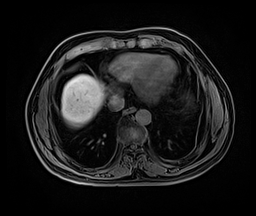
Preoperative liver MRI, hepatobiliary phase (gadoxetate): 6 axial images, cranial to caudal.
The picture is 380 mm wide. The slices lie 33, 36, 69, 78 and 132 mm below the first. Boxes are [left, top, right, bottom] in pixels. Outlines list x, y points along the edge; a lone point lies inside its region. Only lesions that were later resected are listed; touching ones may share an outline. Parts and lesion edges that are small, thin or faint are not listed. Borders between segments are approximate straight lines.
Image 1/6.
Seen here: segments IV, VII and VIII.
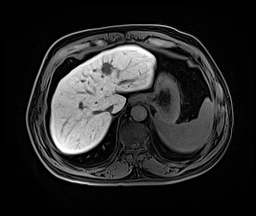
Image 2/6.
Seen here: segments I, II, IV, VII and VIII. Focal liver lesion at [101, 63, 113, 75], in segment II, longest diameter 20 mm here, darker than the surrounding parenchyma.
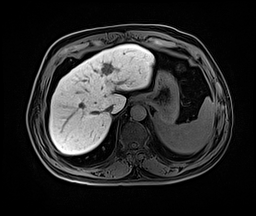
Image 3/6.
Seen here: segments I, II, IV, VII and VIII. Focal liver lesion at [101, 63, 113, 75], in segment II, longest diameter 21 mm here, hypointense relative to the liver.
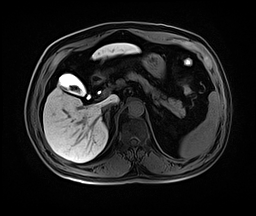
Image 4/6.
Seen here: segments I, III, V and VI.
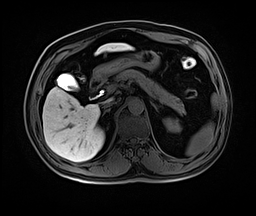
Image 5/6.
Seen here: segments III, V and VI.
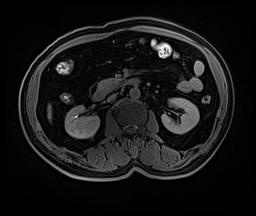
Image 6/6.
Seen here: the liver.
Overall: focal liver lesion in segment II, up to 21 mm across; later resected. Pathology result on record: intrahepatic cholangiocarcinoma. Pathology of the surrounding liver: fibrosis or cirrhosis.